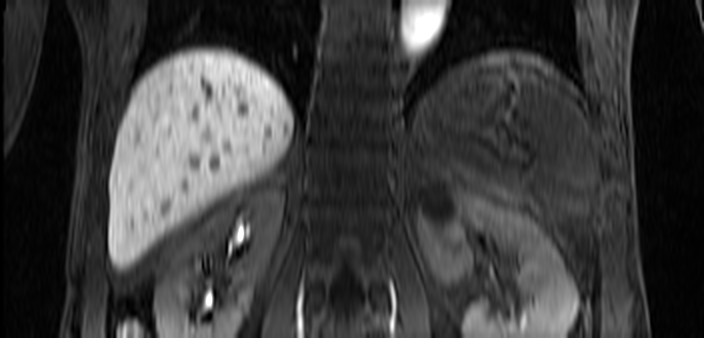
Hepatobiliary-phase MRI of the liver with Gd-EOB-DTPA, coronal reformat.
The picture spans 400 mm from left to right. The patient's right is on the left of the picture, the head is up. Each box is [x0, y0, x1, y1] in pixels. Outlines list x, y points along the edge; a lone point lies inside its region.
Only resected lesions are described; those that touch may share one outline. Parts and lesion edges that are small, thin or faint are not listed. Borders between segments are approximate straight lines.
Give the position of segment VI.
Outline 110,169 267,169 267,172 255,173 244,184 235,184 232,189 213,194 194,216 188,216 174,231 161,237 132,268 113,268 108,252.
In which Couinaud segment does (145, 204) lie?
Segment VI.
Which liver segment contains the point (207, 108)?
Segment VII.
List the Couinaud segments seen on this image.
Segments VI and VII.